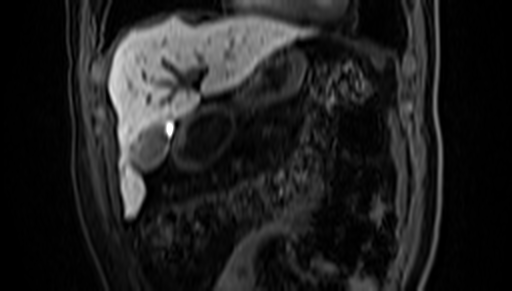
Hepatobiliary-phase MRI of the liver with Gd-EOB-DTPA, coronal reconstruction from the axial series.
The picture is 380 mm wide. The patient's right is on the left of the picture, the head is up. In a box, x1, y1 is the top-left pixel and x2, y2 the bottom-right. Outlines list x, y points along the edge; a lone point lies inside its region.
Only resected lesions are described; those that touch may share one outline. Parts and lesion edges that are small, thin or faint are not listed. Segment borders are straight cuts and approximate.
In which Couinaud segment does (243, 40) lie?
S2.
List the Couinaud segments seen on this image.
S2, S3, S4, S5 and S8.